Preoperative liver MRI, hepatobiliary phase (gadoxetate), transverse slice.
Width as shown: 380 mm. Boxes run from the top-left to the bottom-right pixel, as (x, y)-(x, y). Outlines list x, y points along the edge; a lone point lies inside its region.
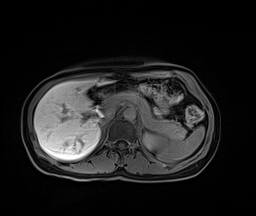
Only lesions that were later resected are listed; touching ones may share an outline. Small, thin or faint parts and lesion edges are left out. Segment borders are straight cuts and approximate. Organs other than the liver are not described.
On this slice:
- Couinaud segment IV: outline (70, 81) (92, 81) (92, 84) (85, 90) (85, 95) (90, 102) (88, 107) (79, 103) (59, 84)
- Couinaud segment V: outline (56, 85) (59, 85) (79, 104) (87, 108) (86, 110) (81, 114) (81, 119) (83, 121) (94, 119) (96, 120) (96, 123) (84, 125) (35, 126) (34, 116) (39, 102) (44, 95)
- Couinaud segment VI: (35, 124)-(99, 158)
- Hepatic lesion: (75, 87)-(81, 91); in Couinaud segment IV; longest diameter 11 mm here; hypointense to the surrounding liver